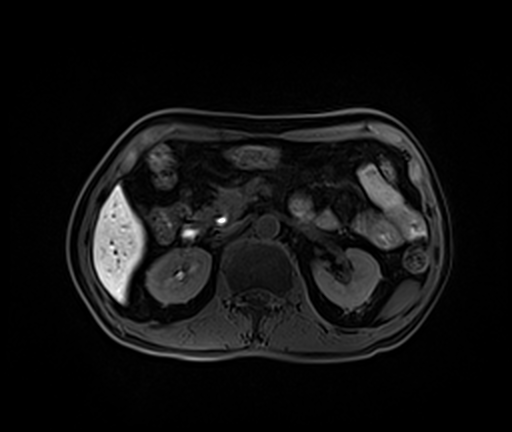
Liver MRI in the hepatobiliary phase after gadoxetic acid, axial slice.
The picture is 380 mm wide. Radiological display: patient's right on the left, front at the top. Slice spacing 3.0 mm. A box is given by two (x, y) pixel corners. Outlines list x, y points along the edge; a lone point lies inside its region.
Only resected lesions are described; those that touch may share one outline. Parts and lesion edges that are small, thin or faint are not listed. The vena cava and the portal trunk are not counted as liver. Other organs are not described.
{"liver": "outline (116, 186) (121, 188) (133, 217) (141, 226) (141, 253) (129, 272) (123, 301) (118, 301) (106, 289) (94, 265) (96, 224) (102, 206)", "spleen": "outline (404, 280) (415, 280) (419, 284) (417, 297) (407, 307) (402, 307) (395, 315) (390, 315) (387, 319) (382, 319) (380, 317) (380, 310) (388, 303) (388, 300) (394, 295) (394, 292)", "right paraspinal muscle group": "outline (218, 308) (235, 308) (242, 316) (251, 318) (251, 335) (243, 334) (241, 347) (180, 349) (154, 341) (146, 335) (150, 330) (187, 330) (198, 323) (198, 318) (208, 312) (215, 312)", "left paraspinal muscle group": "outline (284, 304) (293, 304) (298, 312) (313, 320) (326, 334) (367, 335) (357, 347) (343, 351) (290, 351) (287, 347) (272, 349) (266, 345) (268, 340) (258, 333) (258, 320) (262, 316) (275, 316)"}